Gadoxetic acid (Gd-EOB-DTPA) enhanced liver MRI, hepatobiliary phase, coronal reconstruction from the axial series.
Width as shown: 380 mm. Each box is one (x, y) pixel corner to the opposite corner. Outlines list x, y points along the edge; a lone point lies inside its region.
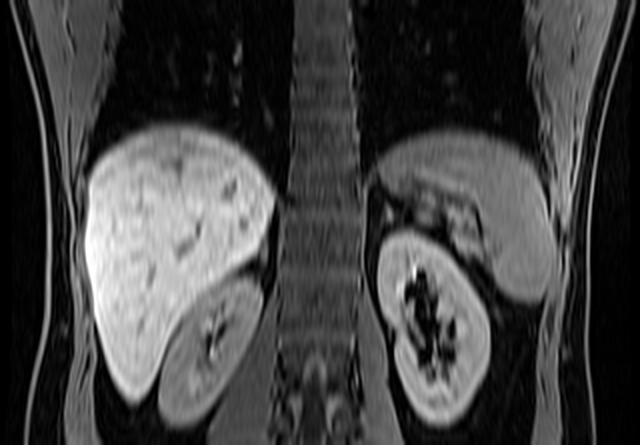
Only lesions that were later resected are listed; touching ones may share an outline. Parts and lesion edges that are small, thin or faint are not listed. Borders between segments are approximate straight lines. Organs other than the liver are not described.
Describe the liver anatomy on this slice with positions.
S6: outline 86,238 259,238 259,241 250,257 238,267 233,267 218,282 213,282 195,302 189,304 171,330 149,388 141,398 126,398 110,372 96,322 92,279 86,261. S7 occupies outline 173,121 180,126 216,131 227,142 235,142 259,168 273,198 260,237 86,237 90,183 98,163 135,131 171,126.